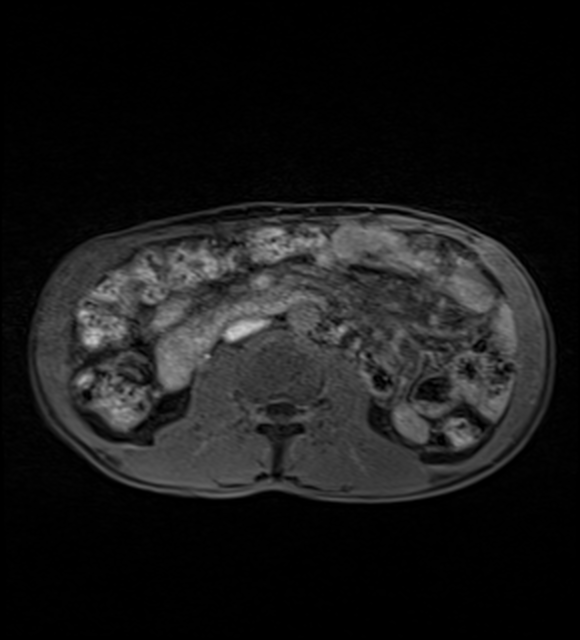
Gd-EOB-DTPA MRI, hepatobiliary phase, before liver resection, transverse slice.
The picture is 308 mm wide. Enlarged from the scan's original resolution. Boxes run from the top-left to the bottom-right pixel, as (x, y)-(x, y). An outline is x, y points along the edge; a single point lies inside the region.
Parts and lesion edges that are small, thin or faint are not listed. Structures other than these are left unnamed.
Anatomy and findings:
- Right back muscle group (paraspinal): (227, 456)
- Left back muscle group (paraspinal): (343, 459)